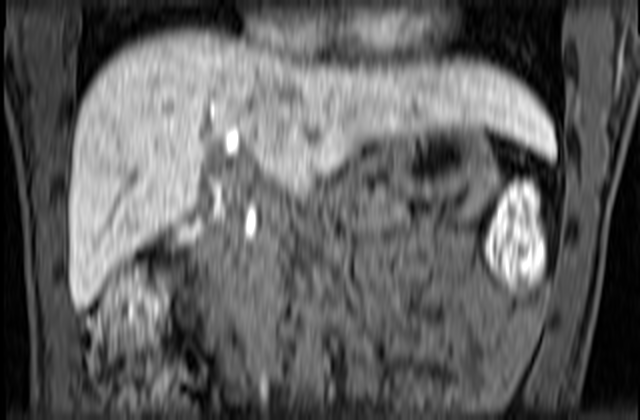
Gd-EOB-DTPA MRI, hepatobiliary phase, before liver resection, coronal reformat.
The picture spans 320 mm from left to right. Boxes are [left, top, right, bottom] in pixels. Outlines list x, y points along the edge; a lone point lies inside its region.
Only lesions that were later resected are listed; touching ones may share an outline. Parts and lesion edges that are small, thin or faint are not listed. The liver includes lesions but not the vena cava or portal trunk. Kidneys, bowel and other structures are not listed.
The liver lies at outline 175,28 226,35 293,70 490,63 541,106 555,159 496,125 353,132 343,159 328,174 317,174 308,188 285,188 258,166 250,132 223,132 203,148 193,208 117,258 87,306 77,307 70,285 70,190 84,99 123,49 147,35 172,35.
This slice passes through no resected lesion.